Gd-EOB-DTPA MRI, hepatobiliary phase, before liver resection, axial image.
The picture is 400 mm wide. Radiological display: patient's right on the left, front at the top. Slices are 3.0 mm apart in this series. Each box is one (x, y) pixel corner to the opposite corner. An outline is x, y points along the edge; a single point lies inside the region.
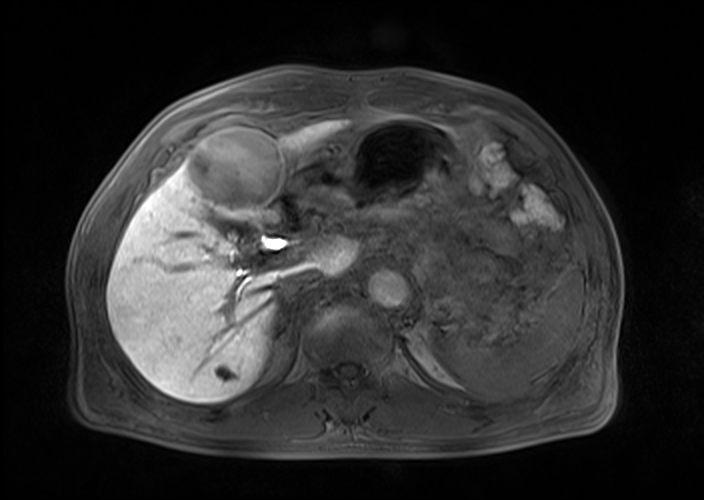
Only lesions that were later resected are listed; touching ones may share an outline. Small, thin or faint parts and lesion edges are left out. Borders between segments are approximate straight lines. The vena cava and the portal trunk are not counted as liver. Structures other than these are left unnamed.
{"liver": "box (108, 128) to (285, 401) and point (313, 132) and box (296, 240) to (355, 275)", "spleen": "outline 568,274 581,278 581,315 577,316 573,341 559,363 513,393 486,391 450,369 448,346 487,348 496,354 517,346 544,315 554,290", "lesion": "(186, 130) to (283, 211); located in segment IV; measuring 56 mm on this slice; hypointense to the surrounding liver"}